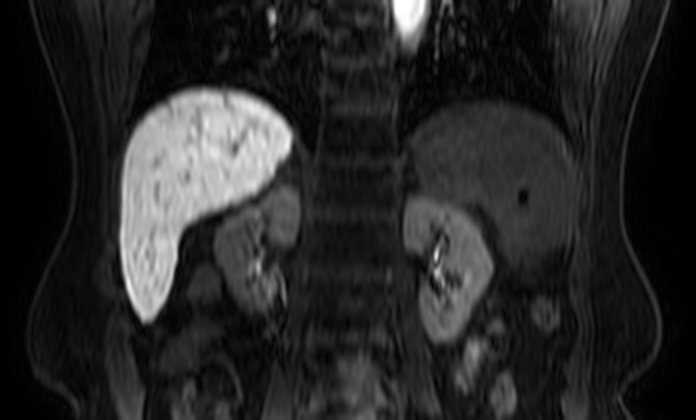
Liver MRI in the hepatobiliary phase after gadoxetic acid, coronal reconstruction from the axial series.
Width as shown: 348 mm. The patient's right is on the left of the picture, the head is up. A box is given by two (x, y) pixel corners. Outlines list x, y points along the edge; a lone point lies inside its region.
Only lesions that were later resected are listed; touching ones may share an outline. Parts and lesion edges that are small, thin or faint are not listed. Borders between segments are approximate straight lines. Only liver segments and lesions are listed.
{"segment VI": "outline (126, 160) (277, 160) (273, 174) (256, 191) (212, 211) (203, 211) (181, 229) (171, 282) (152, 319) (141, 319) (132, 302) (120, 254) (122, 173)", "segment VII": "outline (187, 88) (222, 88) (225, 92) (254, 96) (287, 125) (291, 133) (287, 154) (282, 159) (126, 159) (128, 145) (144, 117)"}
No resected lesion lies on this slice.